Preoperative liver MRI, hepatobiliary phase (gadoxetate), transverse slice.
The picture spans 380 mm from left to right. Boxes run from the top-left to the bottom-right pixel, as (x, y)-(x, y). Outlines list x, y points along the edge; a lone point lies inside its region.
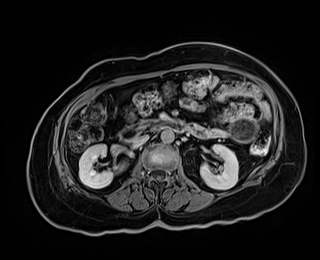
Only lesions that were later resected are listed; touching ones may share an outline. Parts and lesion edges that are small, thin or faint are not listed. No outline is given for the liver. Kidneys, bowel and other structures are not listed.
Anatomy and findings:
- Right paraspinal musculature: outline (128, 188) (131, 191) (135, 189) (143, 190) (144, 188) (152, 190) (154, 197) (152, 201) (148, 203) (148, 207) (146, 209) (136, 209) (132, 207) (130, 210) (121, 210) (108, 202) (107, 196) (109, 194) (116, 193)
- Left paraspinal musculature: outline (175, 187) (192, 193) (211, 194) (213, 195) (213, 199) (205, 207) (197, 210) (186, 211) (187, 206) (183, 204) (178, 209) (170, 211) (165, 208) (162, 193) (164, 190)